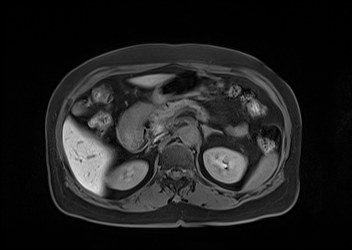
Gd-EOB-DTPA MRI, hepatobiliary phase, before liver resection, axial slice.
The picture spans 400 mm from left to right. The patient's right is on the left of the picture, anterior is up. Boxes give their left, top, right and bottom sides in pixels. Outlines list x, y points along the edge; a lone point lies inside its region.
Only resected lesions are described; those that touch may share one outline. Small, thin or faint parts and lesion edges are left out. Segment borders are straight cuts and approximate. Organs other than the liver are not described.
{"S3": "(149, 80)", "S5": "(83, 152)", "S6": "(92, 178)"}
No resected lesion lies on this slice.